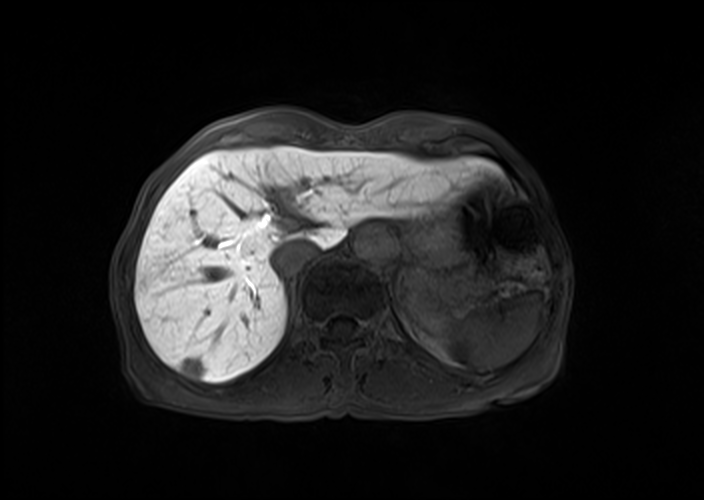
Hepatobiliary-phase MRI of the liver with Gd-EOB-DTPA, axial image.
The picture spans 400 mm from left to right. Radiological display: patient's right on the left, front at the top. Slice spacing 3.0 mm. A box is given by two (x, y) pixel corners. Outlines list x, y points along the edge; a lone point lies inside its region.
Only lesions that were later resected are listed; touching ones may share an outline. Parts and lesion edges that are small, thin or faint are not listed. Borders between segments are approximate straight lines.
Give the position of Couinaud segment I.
Outline (322, 226) (345, 228) (347, 235) (329, 249) (322, 249) (307, 237) (288, 239) (290, 234).
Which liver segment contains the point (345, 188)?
Couinaud segment III.
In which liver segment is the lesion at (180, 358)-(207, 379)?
Couinaud segment VII.
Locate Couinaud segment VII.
Outline (268, 266) (273, 266) (281, 280) (287, 317) (279, 345) (261, 363) (229, 381) (202, 381) (172, 369) (148, 345) (136, 309) (136, 284) (201, 278) (206, 274).
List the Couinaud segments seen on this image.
Couinaud segments I, III, IV, VII and VIII.